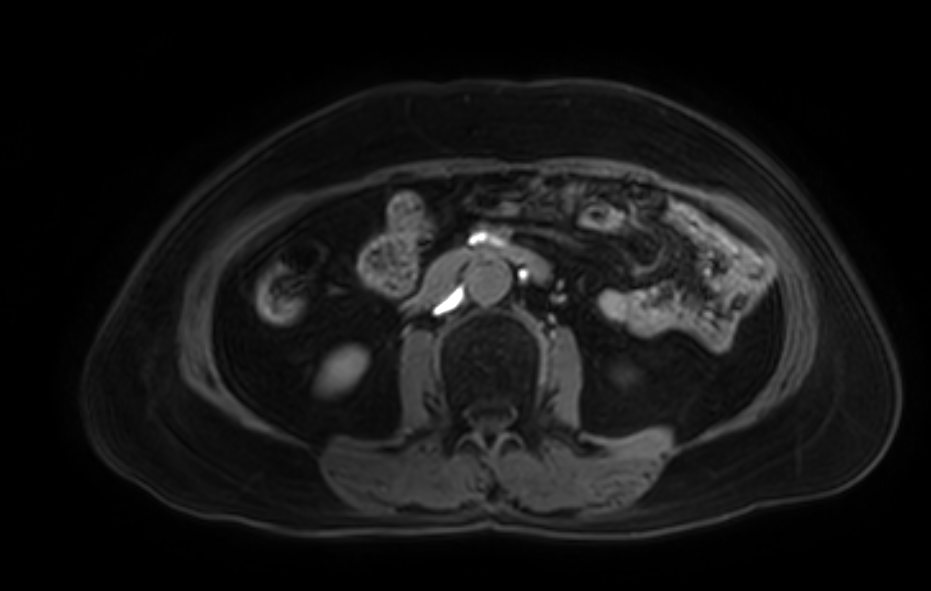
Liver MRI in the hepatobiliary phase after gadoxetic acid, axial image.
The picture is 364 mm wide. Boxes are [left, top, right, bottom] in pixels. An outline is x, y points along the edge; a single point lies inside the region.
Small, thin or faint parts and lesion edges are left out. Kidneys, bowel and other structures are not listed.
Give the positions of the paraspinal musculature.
The right paraspinal musculature is seen at [322, 435, 490, 512]. The left paraspinal musculature occupies [500, 439, 663, 515].